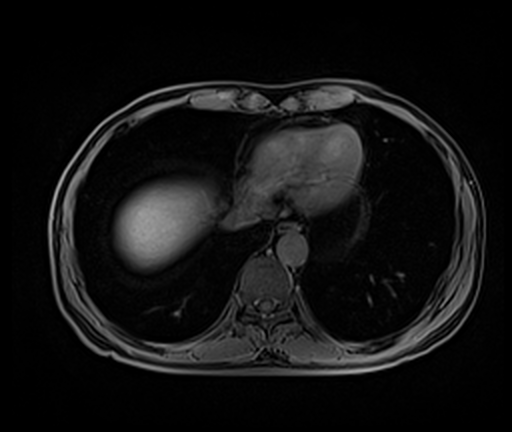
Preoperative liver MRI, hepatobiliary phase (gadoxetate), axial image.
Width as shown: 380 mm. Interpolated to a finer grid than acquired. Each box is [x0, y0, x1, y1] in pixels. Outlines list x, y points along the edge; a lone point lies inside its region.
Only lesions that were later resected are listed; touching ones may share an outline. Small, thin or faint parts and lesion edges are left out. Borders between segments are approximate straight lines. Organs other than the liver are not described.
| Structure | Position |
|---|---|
| segment IV | outline 176,184 189,184 201,188 209,198 209,213 198,215 161,197 146,193 146,190 156,186 175,186 |
| segment VIII | outline 140,194 151,194 203,216 205,223 179,251 138,265 122,251 118,243 118,220 122,210 |